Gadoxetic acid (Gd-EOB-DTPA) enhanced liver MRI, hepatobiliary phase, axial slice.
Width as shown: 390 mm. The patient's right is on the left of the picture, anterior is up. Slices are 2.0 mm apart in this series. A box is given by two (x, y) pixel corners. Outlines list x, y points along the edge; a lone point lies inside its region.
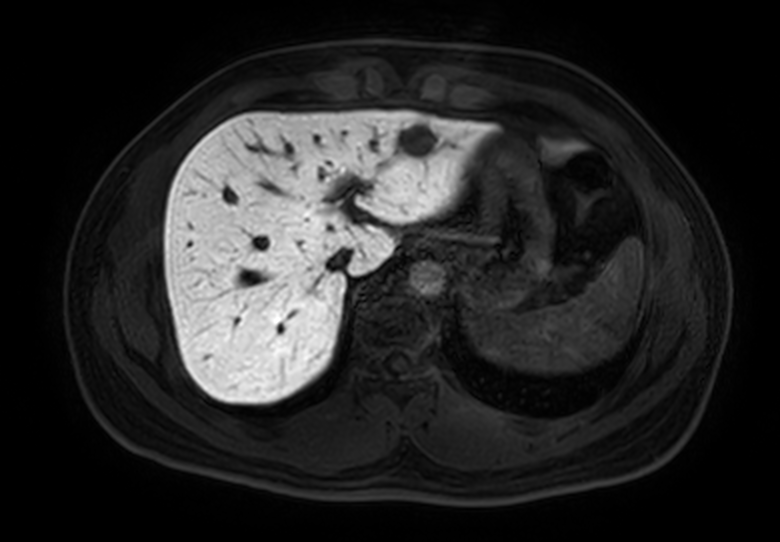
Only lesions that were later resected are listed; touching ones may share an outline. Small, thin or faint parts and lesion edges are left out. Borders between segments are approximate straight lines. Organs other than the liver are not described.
Segment I: outline (368, 224) (381, 226) (391, 234) (393, 251) (379, 269) (354, 277) (348, 271) (354, 248) (344, 247) (332, 255) (332, 238) (346, 230) (363, 230). Segment II occupies outline (322, 110) (435, 112) (503, 129) (475, 142) (467, 159) (461, 160) (455, 197) (433, 215) (409, 225) (382, 221) (365, 207) (352, 205) (352, 192) (346, 187) (333, 200) (349, 226) (338, 233) (326, 225) (316, 117). Segment IV: outline (260, 112) (315, 114) (321, 142) (325, 223) (202, 137) (222, 122). Segment VII is seen at outline (324, 260) (331, 260) (325, 271) (341, 274) (345, 283) (341, 329) (321, 371) (291, 393) (251, 403) (224, 403) (202, 393) (192, 383) (174, 347) (164, 288) (205, 284). Segment VIII lies at outline (200, 138) (335, 230) (337, 235) (331, 238) (333, 257) (205, 283) (164, 287) (166, 198) (186, 154). Liver lesion: outline (412, 124) (423, 124) (431, 128) (433, 137) (437, 140) (433, 149) (423, 157) (406, 153) (400, 143) (402, 130), located in segment II, measuring 19 mm on this slice, hypointense relative to the liver.